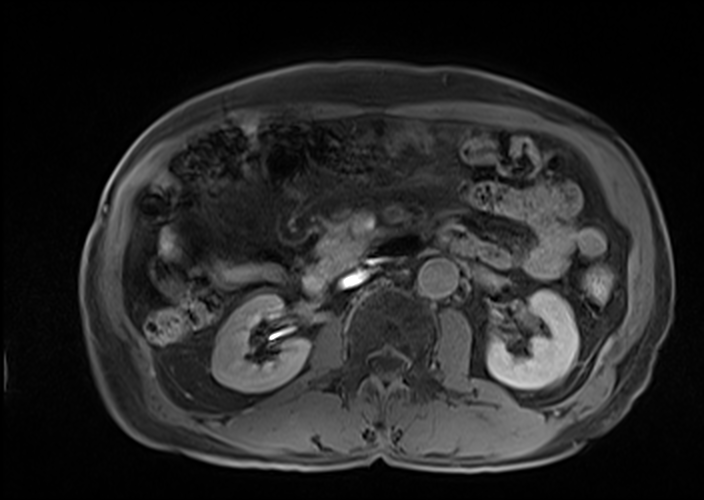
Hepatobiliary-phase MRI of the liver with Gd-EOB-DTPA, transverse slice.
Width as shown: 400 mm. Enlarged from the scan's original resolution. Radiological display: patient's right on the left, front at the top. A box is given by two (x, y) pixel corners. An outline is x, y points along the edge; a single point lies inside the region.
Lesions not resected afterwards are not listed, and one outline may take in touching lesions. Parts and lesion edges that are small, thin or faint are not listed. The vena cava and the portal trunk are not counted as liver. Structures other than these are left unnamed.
Located structures:
- Liver: outline (164, 232) (169, 232) (175, 240) (175, 249) (169, 255) (162, 255) (158, 251) (158, 238)
- Right paraspinal muscle group: outline (312, 390) (335, 394) (342, 406) (356, 398) (371, 406) (373, 417) (369, 427) (361, 432) (361, 447) (340, 453) (322, 447) (314, 439) (313, 453) (309, 449) (264, 451) (236, 443) (224, 431) (226, 424) (234, 418) (283, 404)
- Left paraspinal muscle group: outline (434, 398) (450, 406) (515, 400) (539, 412) (543, 429) (537, 439) (511, 451) (454, 453) (450, 449) (402, 455) (396, 445) (398, 434) (386, 421) (390, 406) (394, 402) (423, 404)
This slice passes through no resected lesion.